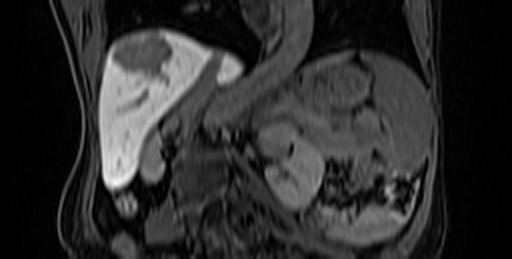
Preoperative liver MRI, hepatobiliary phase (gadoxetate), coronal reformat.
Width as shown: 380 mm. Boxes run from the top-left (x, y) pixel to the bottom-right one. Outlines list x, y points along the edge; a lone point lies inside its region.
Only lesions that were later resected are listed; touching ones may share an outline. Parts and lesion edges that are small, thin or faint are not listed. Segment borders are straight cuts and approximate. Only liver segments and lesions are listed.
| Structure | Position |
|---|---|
| segment I (caudate lobe) | (230, 69) |
| segment VI (right posterior section, inferior) | (123, 124) |
| segment VII (right posterior section, superior) | (151, 64) |
| liver lesion | (112, 24) to (171, 76); lying in segment VII; longest diameter 45 mm here; hypointense to the surrounding liver |